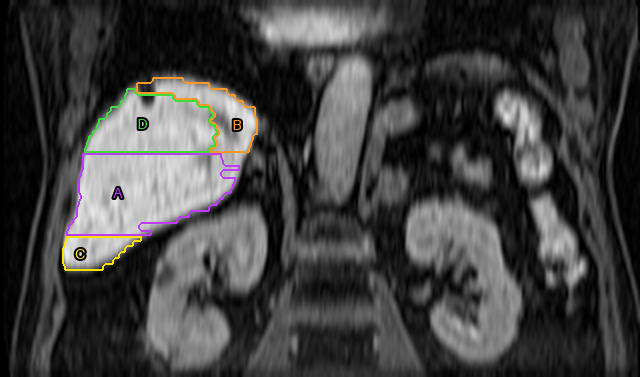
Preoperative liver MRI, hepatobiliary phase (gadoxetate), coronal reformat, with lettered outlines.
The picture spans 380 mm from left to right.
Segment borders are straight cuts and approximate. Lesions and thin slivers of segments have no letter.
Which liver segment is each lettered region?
A: segment V
B: segment VII
C: segment VI
D: segment VIII